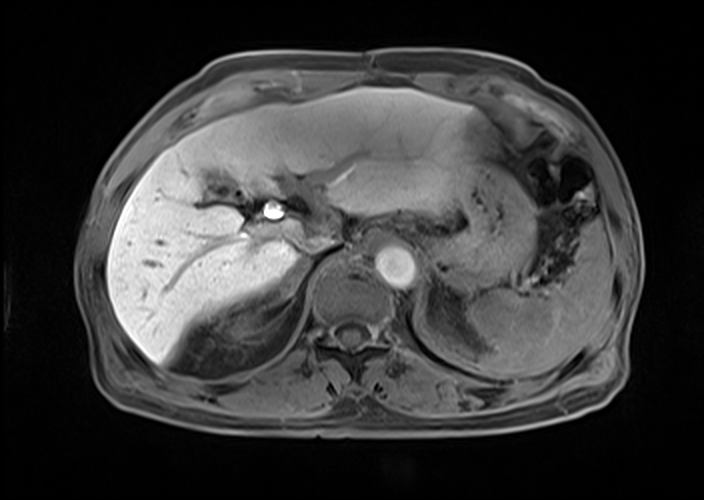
Hepatobiliary-phase MRI of the liver with Gd-EOB-DTPA, axial slice.
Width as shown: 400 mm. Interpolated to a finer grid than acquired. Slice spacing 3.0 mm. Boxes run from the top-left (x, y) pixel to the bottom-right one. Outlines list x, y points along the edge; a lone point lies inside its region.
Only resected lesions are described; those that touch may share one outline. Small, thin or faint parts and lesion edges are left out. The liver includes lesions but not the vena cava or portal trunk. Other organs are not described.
The liver occupies outline 354,88 413,88 485,116 479,149 447,211 396,209 368,217 328,203 301,175 246,185 229,171 206,171 195,202 200,208 237,210 248,236 283,238 299,259 271,287 186,329 165,365 152,363 122,331 106,279 118,216 150,164 186,134 230,114 307,104. The spleen is seen at outline 592,226 601,230 607,246 607,291 579,341 551,363 511,369 484,363 482,356 493,354 494,346 466,312 496,290 507,290 520,302 551,292 568,277 580,236.
No lesion that was later resected is cut by this slice.